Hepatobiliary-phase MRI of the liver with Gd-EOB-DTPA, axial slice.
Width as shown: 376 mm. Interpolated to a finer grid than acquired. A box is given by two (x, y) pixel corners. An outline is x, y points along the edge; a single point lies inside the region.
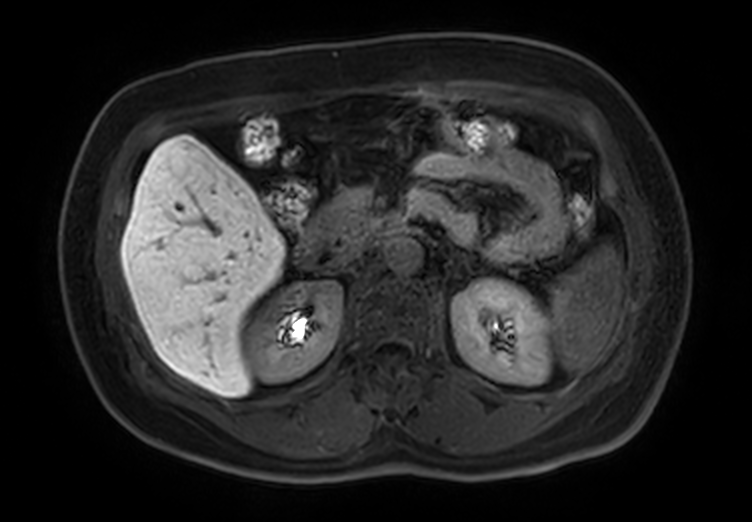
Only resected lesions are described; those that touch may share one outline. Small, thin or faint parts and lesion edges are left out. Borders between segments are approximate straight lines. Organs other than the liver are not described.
Segment V lies at (122, 136)-(283, 275). Segment VI lies at (126, 274)-(275, 395).
No resected lesion lies on this slice.